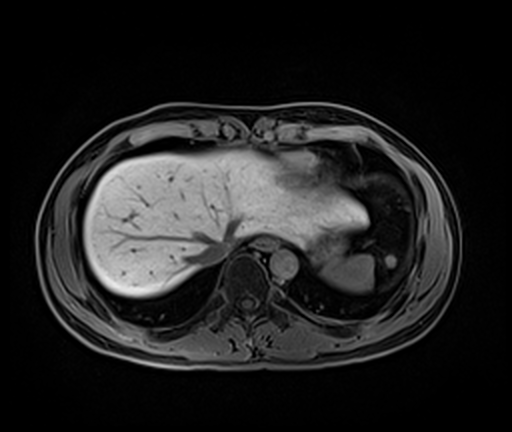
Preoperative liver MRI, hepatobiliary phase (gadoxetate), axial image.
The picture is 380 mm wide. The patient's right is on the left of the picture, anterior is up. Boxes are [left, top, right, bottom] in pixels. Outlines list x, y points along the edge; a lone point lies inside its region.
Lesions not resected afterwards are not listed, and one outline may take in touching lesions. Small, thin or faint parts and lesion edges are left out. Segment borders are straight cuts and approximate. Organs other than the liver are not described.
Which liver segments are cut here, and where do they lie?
Segment 2 lies at (258, 201). Segment 4 lies at (195, 187). Segment 7 lies at (132, 273). Segment 8 is seen at (123, 216).
No resected lesion lies on this slice.